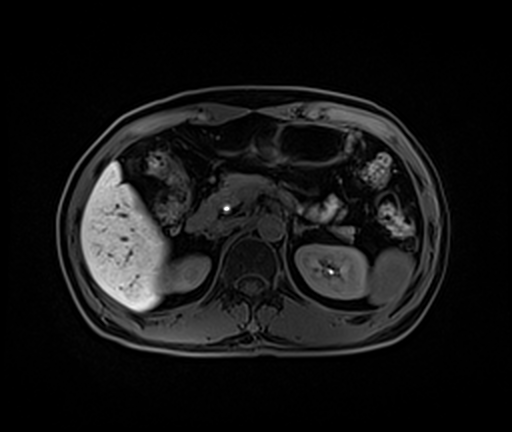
Liver MRI in the hepatobiliary phase after gadoxetic acid, axial image.
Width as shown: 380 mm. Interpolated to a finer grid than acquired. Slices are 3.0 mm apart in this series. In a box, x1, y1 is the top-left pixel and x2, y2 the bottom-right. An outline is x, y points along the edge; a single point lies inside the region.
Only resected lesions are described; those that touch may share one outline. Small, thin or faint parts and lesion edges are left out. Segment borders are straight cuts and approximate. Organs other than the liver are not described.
{"Couinaud segment V": "x1=82 y1=160 x2=161 y2=235", "Couinaud segment VI": "x1=82 y1=234 x2=163 y2=311"}
No resected lesion lies on this slice.